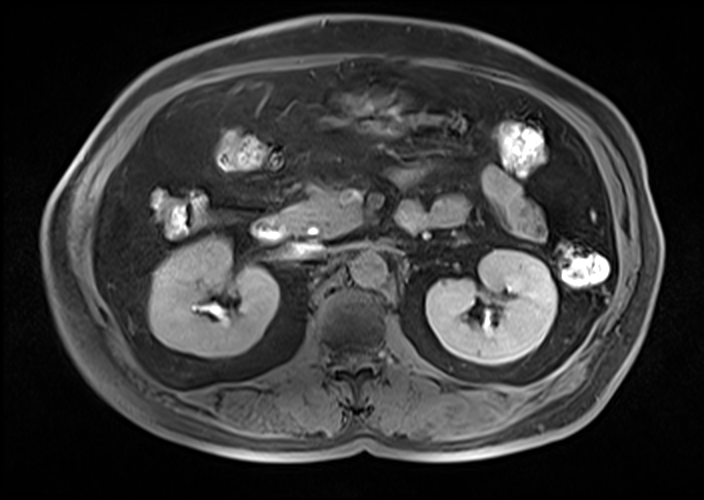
Gd-EOB-DTPA MRI, hepatobiliary phase, before liver resection, transverse slice.
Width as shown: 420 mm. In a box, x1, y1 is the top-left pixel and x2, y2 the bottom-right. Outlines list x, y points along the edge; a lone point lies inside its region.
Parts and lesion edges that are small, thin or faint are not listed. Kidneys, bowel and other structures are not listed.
Right paraspinal musculature: outline 304,378 315,378 324,388 341,384 349,390 349,397 341,404 341,425 331,435 318,431 296,433 291,437 262,437 240,431 218,415 222,400 228,396 273,394 282,386. The left paraspinal musculature is seen at outline 394,374 431,380 442,392 450,394 487,392 501,398 509,409 495,425 467,435 410,437 401,433 384,433 372,423 372,408 366,405 362,390 364,384 387,382.